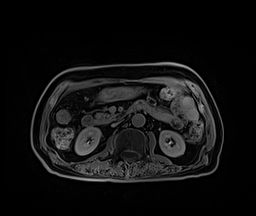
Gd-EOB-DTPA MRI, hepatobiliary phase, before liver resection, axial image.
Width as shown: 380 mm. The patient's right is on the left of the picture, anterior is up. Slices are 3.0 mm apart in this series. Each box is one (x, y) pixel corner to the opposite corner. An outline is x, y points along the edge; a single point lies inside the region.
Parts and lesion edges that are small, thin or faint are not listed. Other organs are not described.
{"right paraspinal muscle group (erector spinae)": "outline 106,159 110,159 111,164 113,166 119,166 122,170 122,174 121,175 100,175 95,173 88,174 87,173 81,172 76,168 76,165 79,164 86,164 96,160 104,161", "left paraspinal muscle group (erector spinae)": "outline 149,162 160,163 163,166 179,166 180,169 173,173 167,173 161,175 138,175 134,173 135,167"}